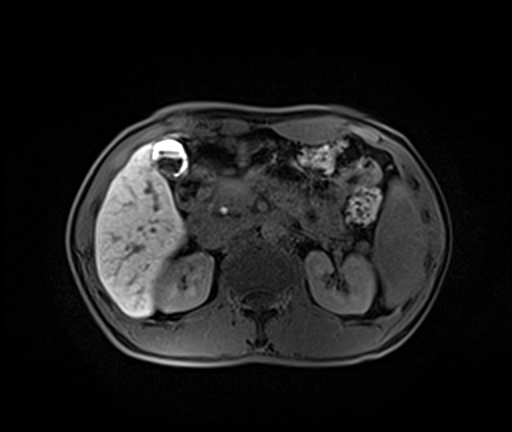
Gd-EOB-DTPA MRI, hepatobiliary phase, before liver resection, axial slice.
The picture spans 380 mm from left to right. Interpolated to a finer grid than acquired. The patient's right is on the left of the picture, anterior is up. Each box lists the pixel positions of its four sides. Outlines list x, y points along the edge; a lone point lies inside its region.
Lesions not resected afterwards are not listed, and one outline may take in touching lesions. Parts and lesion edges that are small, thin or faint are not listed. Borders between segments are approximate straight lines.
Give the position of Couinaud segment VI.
left=96, top=230, right=181, bottom=317.
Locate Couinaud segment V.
left=96, top=146, right=181, bottom=231.
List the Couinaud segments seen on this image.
Couinaud segments V and VI.
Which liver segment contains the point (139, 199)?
Couinaud segment V.